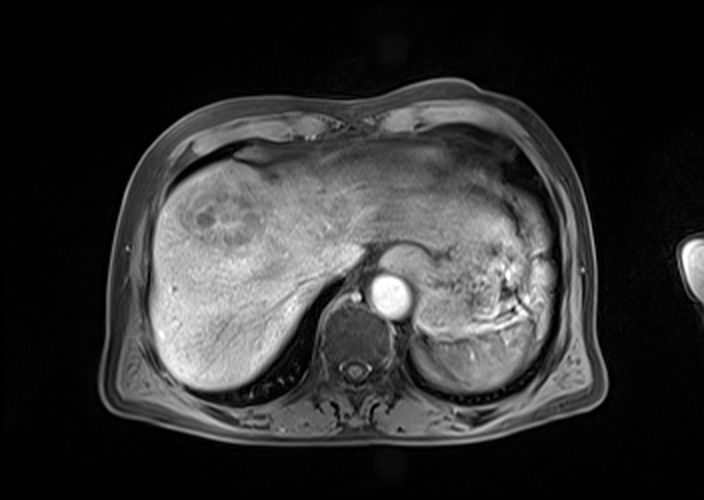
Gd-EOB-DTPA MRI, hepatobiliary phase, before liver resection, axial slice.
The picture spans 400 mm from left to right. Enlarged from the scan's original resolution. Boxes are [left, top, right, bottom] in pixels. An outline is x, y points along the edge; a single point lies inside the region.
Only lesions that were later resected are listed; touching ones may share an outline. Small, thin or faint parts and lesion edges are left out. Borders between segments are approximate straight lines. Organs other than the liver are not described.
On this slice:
- Couinaud segment I: outline 342,242 357,242 358,244 361,244 363,253 353,265 350,265 345,269 338,269 328,261 328,258 330,257 332,250
- Couinaud segment II: [318, 168, 469, 247]
- Couinaud segment IV: outline 224,162 245,166 270,182 286,172 301,172 315,178 337,240 327,261 188,183 204,170
- Couinaud segment VII: outline 312,280 319,280 315,293 299,312 277,351 249,379 219,389 194,387 178,379 160,357 154,322
- Couinaud segment VIII: outline 186,182 323,260 325,267 321,275 297,285 152,321 152,300 156,293 156,228 166,202
- Liver lesion: [186, 178, 269, 245]; located in Couinaud segment VIII, extending into Couinaud segment IV; longest diameter 49 mm here